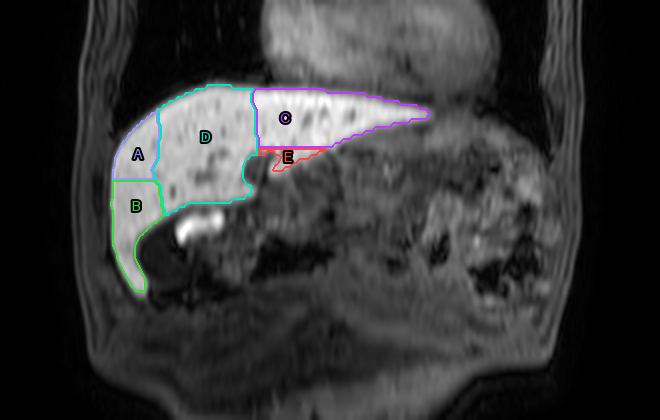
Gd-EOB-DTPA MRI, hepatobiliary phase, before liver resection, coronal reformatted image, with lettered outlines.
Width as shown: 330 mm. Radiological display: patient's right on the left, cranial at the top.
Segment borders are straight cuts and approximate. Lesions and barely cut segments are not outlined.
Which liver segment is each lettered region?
A: Couinaud segment VIII
B: Couinaud segment V
C: Couinaud segment II
D: Couinaud segment IV
E: Couinaud segment III